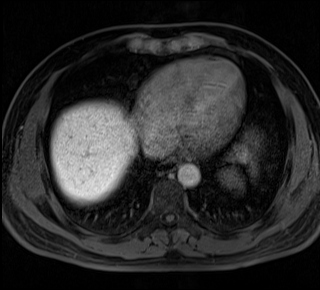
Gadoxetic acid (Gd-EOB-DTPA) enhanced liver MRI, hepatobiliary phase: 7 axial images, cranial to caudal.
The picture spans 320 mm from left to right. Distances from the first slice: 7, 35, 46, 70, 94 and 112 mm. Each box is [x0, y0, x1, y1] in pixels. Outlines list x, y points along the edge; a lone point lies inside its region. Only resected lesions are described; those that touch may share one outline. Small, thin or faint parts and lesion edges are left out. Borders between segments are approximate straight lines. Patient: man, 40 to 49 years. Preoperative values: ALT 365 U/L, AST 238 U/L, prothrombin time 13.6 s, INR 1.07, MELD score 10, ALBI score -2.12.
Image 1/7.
Cuts S4, S7 and S8.
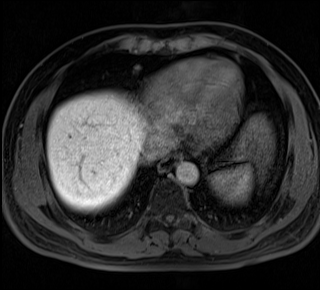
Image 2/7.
Cuts S4, S7 and S8.
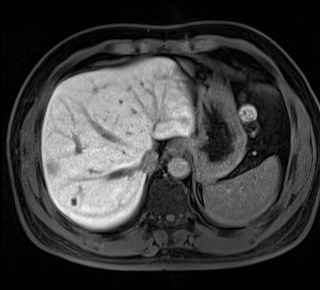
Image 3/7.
Cuts S2, S4, S7 and S8. Liver lesion at [45, 157, 61, 178], lying in S8, 22 mm across on this slice, hypointense relative to the liver.
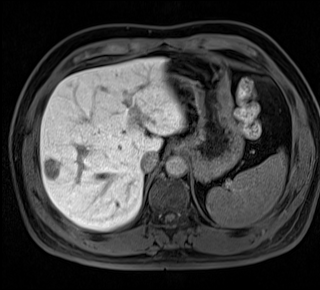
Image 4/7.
Cuts S1, S2, S4, S7 and S8. Liver lesion at [43, 156, 62, 180], located in S8, measuring 26 mm on this slice, hypointense to the surrounding liver.
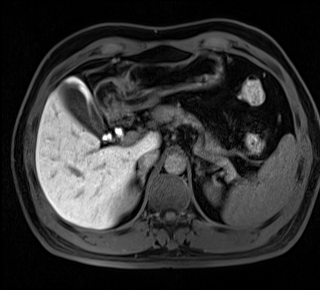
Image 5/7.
Cuts S1, S5 and S6.
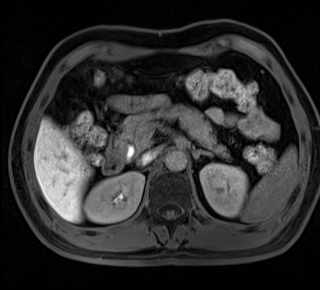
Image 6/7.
Cuts S5 and S6.
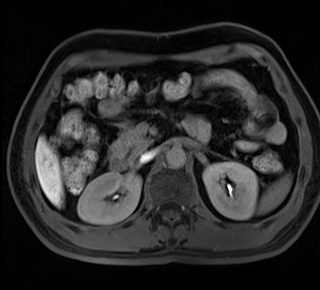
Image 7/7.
Cuts the liver.
Overall: liver lesion in S8, up to 26 mm across; later resected. Pathology result on record: hepatocellular carcinoma.
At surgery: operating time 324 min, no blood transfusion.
No post-hepatectomy liver failure of grade B or C was recorded.